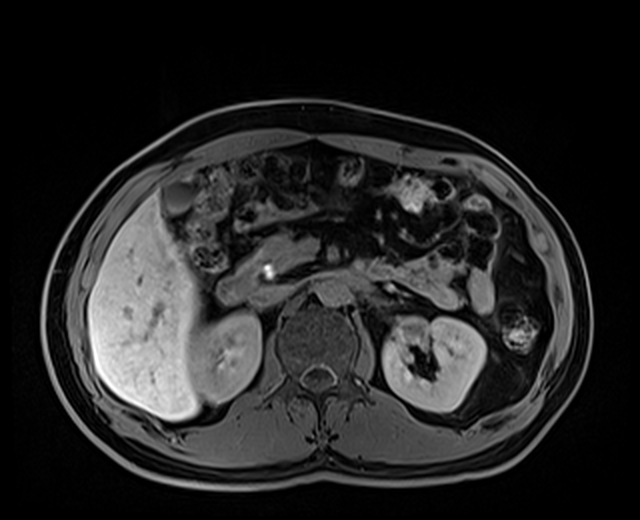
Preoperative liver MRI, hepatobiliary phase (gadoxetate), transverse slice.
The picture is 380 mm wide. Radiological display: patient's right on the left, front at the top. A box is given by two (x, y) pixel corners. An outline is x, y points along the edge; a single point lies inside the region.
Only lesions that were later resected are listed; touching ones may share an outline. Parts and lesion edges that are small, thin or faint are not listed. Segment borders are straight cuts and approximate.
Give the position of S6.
Outline (188, 314) (193, 314) (193, 319) (187, 332) (185, 367) (197, 402) (195, 413) (181, 419) (160, 417) (120, 397) (102, 379) (90, 341) (92, 328).
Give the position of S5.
Outline (150, 196) (157, 196) (161, 221) (191, 278) (195, 313) (90, 329) (90, 296) (108, 248) (126, 220).
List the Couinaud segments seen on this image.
S5 and S6.
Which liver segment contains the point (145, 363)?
S6.